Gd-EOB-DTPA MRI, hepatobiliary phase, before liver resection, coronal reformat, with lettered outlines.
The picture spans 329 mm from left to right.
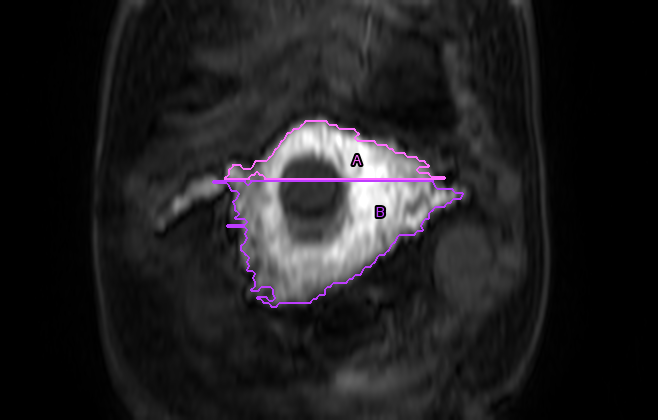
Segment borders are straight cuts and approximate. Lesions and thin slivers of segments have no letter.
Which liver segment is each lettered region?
A: segment II
B: segment III